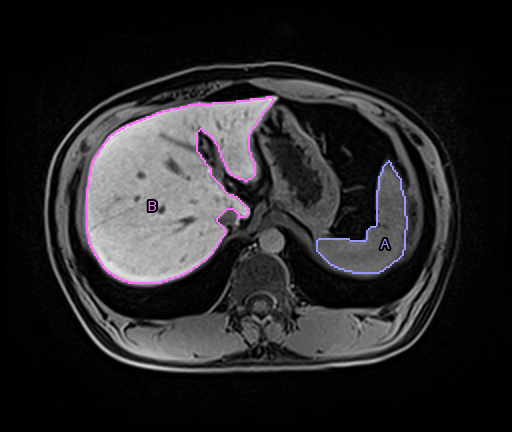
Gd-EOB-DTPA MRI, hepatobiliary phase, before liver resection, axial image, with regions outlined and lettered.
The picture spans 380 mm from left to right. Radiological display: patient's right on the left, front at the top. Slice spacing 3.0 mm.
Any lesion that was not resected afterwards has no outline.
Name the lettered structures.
A: spleen
B: liver